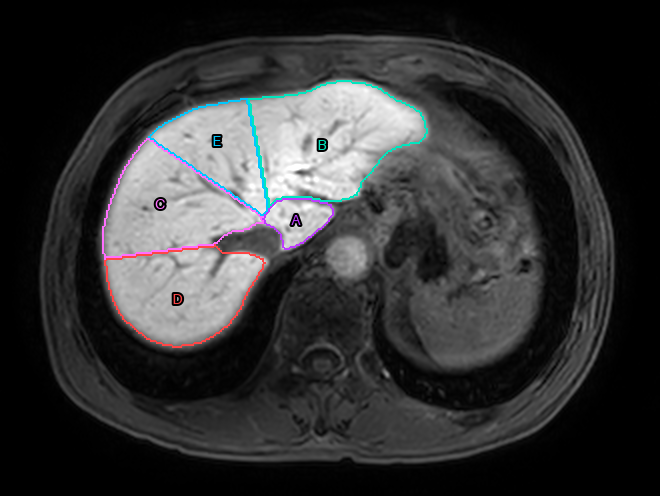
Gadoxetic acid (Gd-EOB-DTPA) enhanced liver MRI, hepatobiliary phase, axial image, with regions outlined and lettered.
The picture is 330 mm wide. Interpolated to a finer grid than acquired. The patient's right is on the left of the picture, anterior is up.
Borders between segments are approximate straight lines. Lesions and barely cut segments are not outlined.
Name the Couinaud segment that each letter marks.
A: segment I
B: segment II
C: segment VIII
D: segment VII
E: segment IV